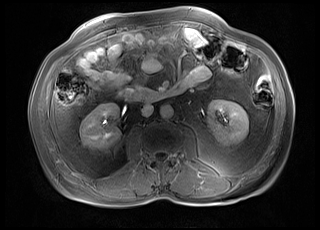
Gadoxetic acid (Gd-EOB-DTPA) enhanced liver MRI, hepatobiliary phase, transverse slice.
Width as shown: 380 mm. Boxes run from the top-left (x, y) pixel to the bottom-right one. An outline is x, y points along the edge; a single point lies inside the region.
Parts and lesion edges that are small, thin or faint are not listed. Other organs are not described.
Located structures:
- Right back muscle group (paraspinal): (94, 169) to (157, 197)
- Left back muscle group (paraspinal): (166, 165) to (228, 196)